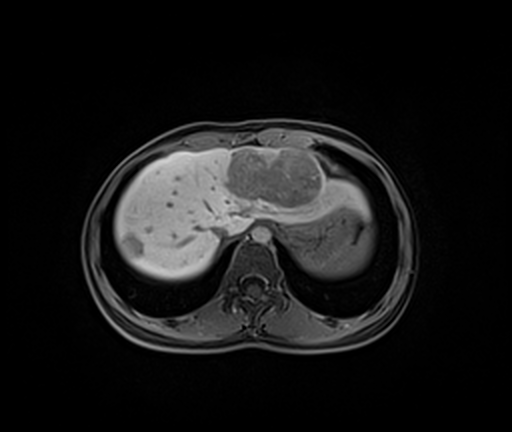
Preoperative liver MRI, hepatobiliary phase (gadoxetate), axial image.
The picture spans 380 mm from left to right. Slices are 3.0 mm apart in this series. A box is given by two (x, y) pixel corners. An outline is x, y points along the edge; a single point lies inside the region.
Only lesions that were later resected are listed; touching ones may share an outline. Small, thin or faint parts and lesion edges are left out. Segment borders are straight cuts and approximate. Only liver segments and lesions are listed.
Couinaud segment I: (233, 223). Couinaud segment II: (286, 184). Couinaud segment IV lies at (216, 172). Couinaud segment VII lies at (174, 254). Couinaud segment VIII: (163, 197). Focal liver lesion 1: (122, 232)-(143, 257), located in Couinaud segment VII, 20 mm across on this slice, hypointense relative to the liver. Focal liver lesion 2: (226, 148)-(321, 207), located in Couinaud segment II, extending into Couinaud segment IV, measuring 73 mm on this slice, darker than the surrounding parenchyma.